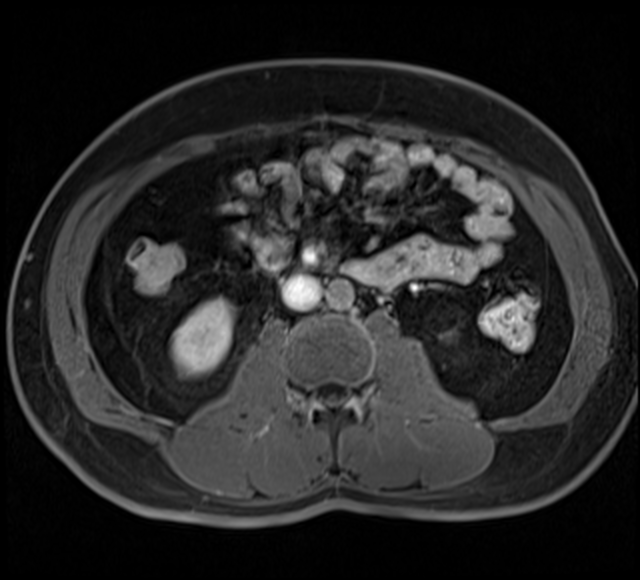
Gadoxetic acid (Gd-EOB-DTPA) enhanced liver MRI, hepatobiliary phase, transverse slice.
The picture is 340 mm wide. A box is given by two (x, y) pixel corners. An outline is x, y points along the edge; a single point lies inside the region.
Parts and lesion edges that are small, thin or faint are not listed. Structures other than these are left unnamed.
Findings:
- Right paraspinal musculature: outline (280, 418) (295, 422) (300, 432) (321, 432) (327, 446) (327, 467) (323, 473) (295, 493) (270, 495) (255, 485) (249, 486) (249, 495) (210, 489) (190, 481) (168, 453) (168, 446) (180, 428) (227, 428) (250, 442) (257, 442)
- Left paraspinal musculature: outline (440, 416) (467, 416) (493, 442) (489, 459) (469, 477) (447, 487) (414, 481) (372, 489) (360, 483) (357, 473) (342, 467) (346, 430) (371, 428) (376, 420) (433, 422)